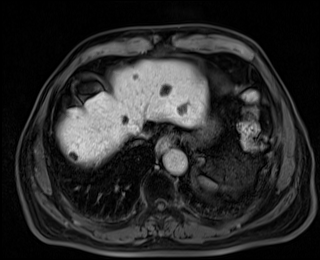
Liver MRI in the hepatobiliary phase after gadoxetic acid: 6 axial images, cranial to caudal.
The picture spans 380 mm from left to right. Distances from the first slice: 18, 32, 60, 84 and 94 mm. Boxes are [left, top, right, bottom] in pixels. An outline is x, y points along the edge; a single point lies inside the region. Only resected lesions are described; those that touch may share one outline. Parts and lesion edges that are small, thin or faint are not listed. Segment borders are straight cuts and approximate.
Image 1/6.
Seen here: Couinaud segments II, IV, VII and VIII.
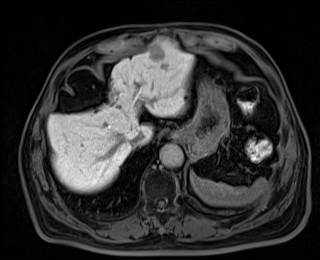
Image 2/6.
Seen here: Couinaud segments I, II, IV, VII and VIII. Hepatic lesion at [148, 42, 165, 62], in Couinaud segment II, 26 mm across on this slice, hypointense to the surrounding liver.
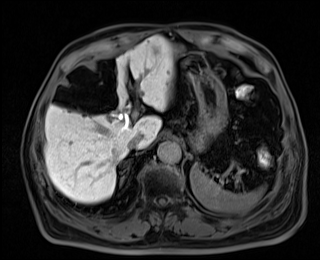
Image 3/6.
Seen here: Couinaud segments I, III, IV, VII and VIII. Hepatic lesion at [152, 45, 160, 54], in Couinaud segment III, 12 mm across on this slice, hypointense relative to the liver.
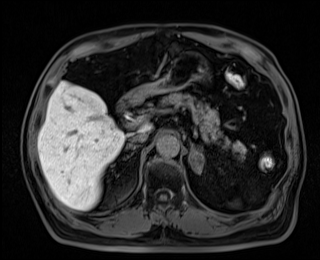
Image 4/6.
Seen here: Couinaud segments I, IV, V and VI.
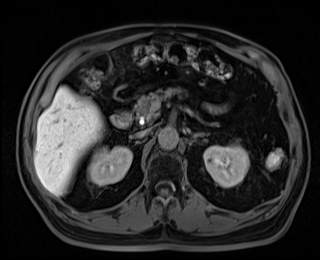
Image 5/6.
Seen here: Couinaud segments IV, V and VI.
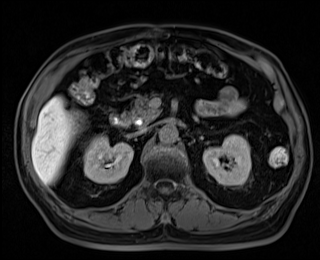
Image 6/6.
Seen here: Couinaud segments V and VI.
Impression: hepatic lesion in Couinaud segments II and III, up to 26 mm across; later resected. Pathology after resection: hepatocellular carcinoma. Non-tumoral liver on pathology: fibrosis or cirrhosis.